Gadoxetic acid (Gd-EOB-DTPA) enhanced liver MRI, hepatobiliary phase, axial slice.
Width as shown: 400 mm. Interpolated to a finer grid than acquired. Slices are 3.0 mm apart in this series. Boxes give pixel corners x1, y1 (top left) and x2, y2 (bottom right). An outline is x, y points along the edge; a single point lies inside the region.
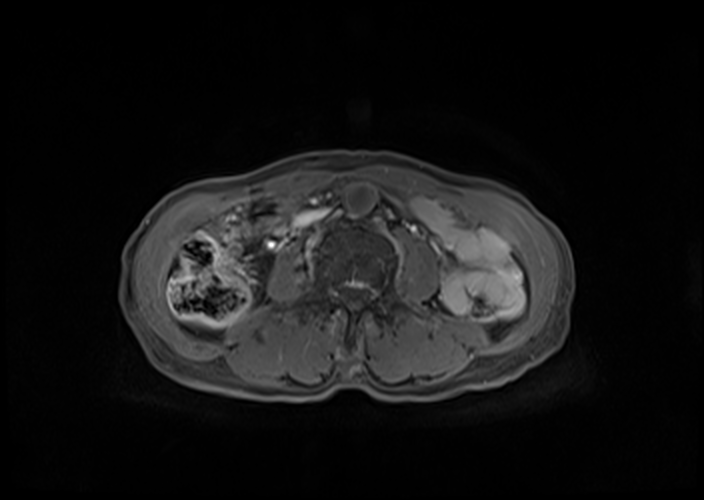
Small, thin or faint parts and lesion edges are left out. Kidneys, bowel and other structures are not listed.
Located structures:
- Right paraspinal muscle group (erector spinae): x1=228 y1=314 x2=339 y2=385
- Left paraspinal muscle group (erector spinae): x1=368 y1=316 x2=465 y2=385